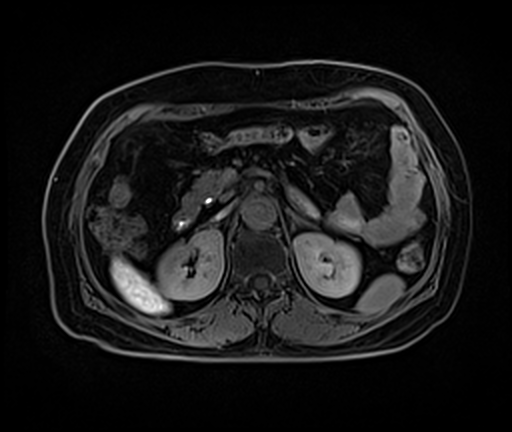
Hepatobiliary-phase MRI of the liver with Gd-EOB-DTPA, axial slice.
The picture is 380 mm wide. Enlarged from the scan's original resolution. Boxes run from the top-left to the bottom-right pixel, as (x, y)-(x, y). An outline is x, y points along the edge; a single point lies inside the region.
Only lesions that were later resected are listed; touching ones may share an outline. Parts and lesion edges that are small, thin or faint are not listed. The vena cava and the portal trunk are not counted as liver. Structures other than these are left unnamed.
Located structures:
- Liver: outline (116, 260) (131, 266) (167, 304) (167, 309) (148, 313) (130, 303) (120, 291) (112, 275) (112, 264)
- Spleen: outline (378, 276) (397, 276) (401, 278) (401, 295) (377, 311) (360, 311) (358, 309) (360, 298) (368, 293) (370, 284)
- Right paraspinal muscle group (erector spinae): outline (226, 298) (231, 300) (229, 303) (233, 304) (236, 312) (239, 310) (241, 315) (253, 324) (251, 335) (239, 341) (226, 339) (221, 345) (192, 343) (172, 335) (174, 328) (191, 328) (198, 318) (213, 310)
- Left paraspinal muscle group (erector spinae): outline (296, 300) (303, 300) (326, 320) (353, 324) (357, 329) (335, 341) (315, 343) (276, 331) (272, 322) (282, 312) (274, 311) (268, 315) (268, 308) (279, 302) (283, 313) (287, 314)
No resected lesion lies on this slice.